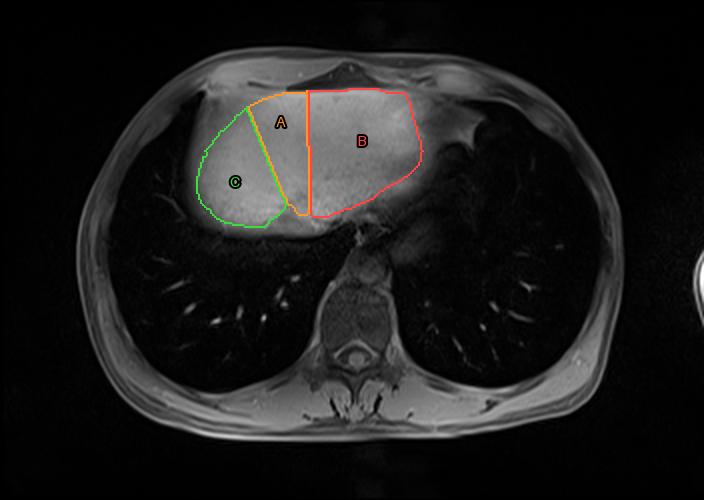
Gd-EOB-DTPA MRI, hepatobiliary phase, before liver resection, transverse slice, with lettered outlines.
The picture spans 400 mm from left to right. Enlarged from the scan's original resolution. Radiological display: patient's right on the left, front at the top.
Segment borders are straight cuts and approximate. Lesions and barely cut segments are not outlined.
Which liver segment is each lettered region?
A: segment IV
B: segment II
C: segment VIII